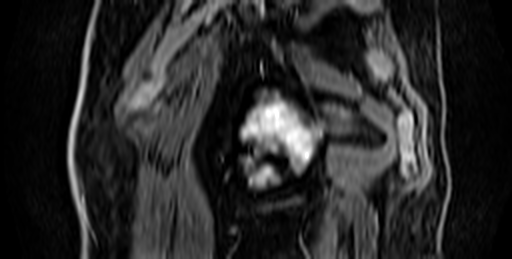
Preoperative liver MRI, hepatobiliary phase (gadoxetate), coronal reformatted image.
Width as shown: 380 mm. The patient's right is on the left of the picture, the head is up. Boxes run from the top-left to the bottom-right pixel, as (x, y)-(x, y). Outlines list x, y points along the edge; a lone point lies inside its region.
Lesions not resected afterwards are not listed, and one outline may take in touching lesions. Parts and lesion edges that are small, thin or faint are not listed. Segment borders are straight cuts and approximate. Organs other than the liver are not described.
Segment III (left lateral section, inferior) lies at outline (275, 101) (280, 101) (311, 134) (311, 152) (298, 169) (292, 164) (286, 146) (279, 141) (271, 149) (257, 137) (242, 136) (248, 118) (261, 105) (273, 105) and outline (263, 166) (270, 166) (271, 167) (275, 175) (275, 180) (274, 181) (265, 181) (262, 185) (255, 185) (254, 183) (250, 180) (250, 179) (252, 175) (254, 174) (257, 170) (260, 170).
No lesion that was later resected is cut by this slice.